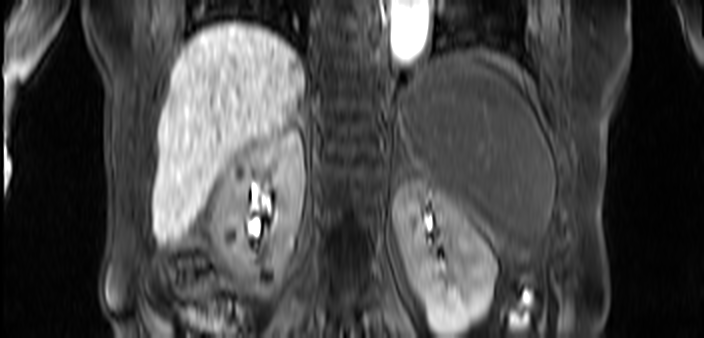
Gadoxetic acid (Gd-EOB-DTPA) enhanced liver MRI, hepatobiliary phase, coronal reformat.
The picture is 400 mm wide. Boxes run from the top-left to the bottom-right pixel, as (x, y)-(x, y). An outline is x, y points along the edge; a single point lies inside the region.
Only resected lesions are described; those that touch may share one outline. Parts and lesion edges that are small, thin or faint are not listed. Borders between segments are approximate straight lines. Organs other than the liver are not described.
S6: outline (158, 127) (271, 127) (266, 136) (257, 136) (254, 142) (242, 142) (231, 157) (225, 159) (211, 180) (211, 188) (203, 196) (201, 209) (174, 242) (161, 242) (154, 230) (154, 186) (160, 167). S7 occupies outline (227, 21) (258, 26) (261, 32) (270, 32) (293, 54) (303, 85) (295, 109) (289, 110) (278, 126) (158, 126) (164, 114) (170, 75) (186, 43) (199, 32) (208, 32) (211, 26) (225, 26).